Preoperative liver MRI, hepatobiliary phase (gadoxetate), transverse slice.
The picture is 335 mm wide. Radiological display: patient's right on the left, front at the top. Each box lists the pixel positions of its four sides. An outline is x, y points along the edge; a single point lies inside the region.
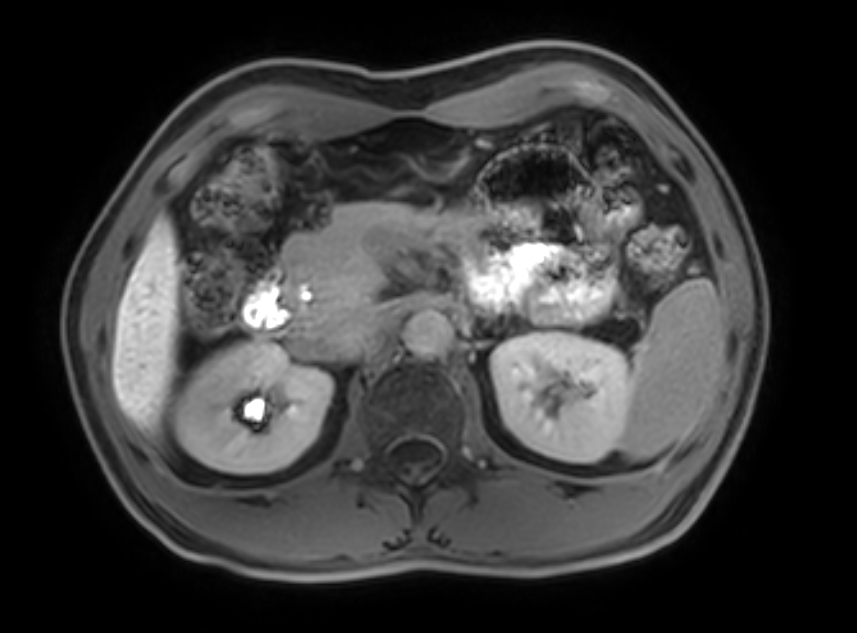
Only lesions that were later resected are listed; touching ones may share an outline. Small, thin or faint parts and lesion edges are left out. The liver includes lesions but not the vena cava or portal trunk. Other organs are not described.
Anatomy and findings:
- Liver: left=114, top=223, right=174, bottom=427
- Spleen: left=630, top=281, right=720, bottom=454
- Right back muscle group (paraspinal): (326, 520)
- Left back muscle group (paraspinal): left=427, top=478, right=643, bottom=549
No lesion that was later resected is cut by this slice.